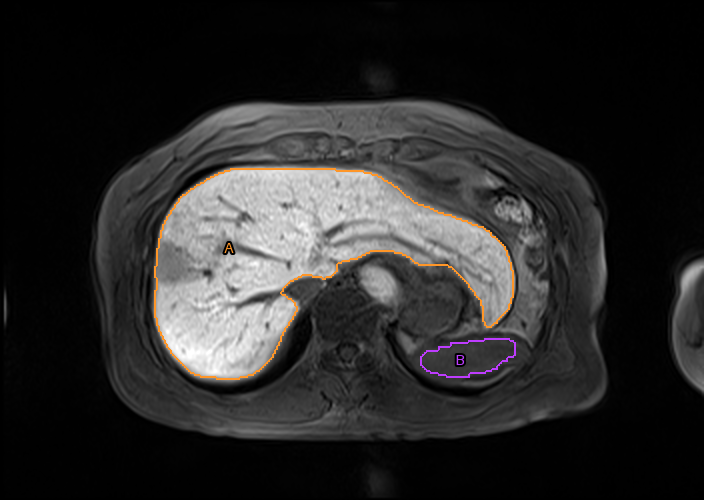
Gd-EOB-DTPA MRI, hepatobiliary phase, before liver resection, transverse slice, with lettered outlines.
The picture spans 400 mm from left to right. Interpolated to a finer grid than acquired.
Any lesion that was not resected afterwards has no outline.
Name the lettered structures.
A: liver
B: spleen